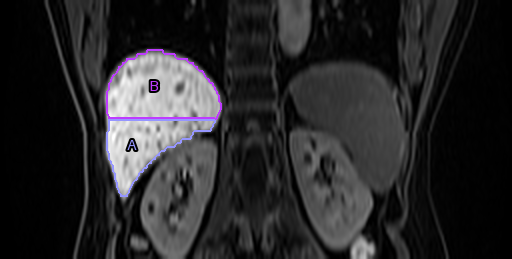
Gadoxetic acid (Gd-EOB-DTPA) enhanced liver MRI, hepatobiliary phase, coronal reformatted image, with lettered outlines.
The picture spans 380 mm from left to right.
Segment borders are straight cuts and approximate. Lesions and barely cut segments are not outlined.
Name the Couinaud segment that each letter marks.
A: Couinaud segment VI
B: Couinaud segment VII